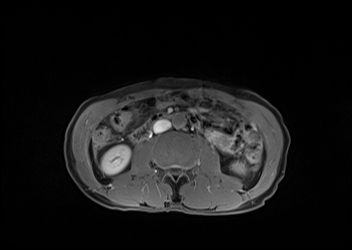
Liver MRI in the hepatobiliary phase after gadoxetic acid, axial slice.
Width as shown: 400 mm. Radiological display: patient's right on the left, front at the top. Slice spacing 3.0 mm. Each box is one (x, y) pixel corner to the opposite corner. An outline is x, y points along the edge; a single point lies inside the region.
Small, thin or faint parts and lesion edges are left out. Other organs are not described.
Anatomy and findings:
- Right paraspinal muscle group (erector spinae): (108, 181) to (170, 206)
- Left paraspinal muscle group (erector spinae): (180, 177) to (240, 207)